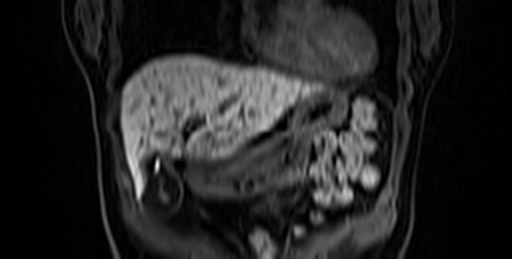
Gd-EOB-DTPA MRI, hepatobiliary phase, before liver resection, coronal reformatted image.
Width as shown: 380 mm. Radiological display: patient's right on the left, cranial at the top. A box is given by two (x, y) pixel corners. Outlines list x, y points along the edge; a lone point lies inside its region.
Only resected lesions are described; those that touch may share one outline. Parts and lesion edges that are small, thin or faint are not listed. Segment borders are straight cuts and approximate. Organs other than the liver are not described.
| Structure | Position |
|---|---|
| segment II | outline (214, 62) (223, 62) (225, 66) (261, 66) (263, 70) (276, 70) (279, 74) (288, 74) (291, 78) (310, 78) (312, 82) (322, 82) (323, 89) (318, 94) (298, 98) (280, 114) (200, 114) (206, 105) (208, 91) (212, 85) |
| segment III | outline (206, 115) (279, 115) (279, 118) (264, 131) (256, 131) (254, 135) (244, 139) (241, 146) (231, 155) (202, 155) (200, 151) (192, 155) (188, 140) (199, 127) (206, 126) |
| segment IV | outline (188, 54) (213, 62) (205, 105) (199, 114) (185, 120) (176, 143) (149, 147) (137, 157) (135, 167) (147, 183) (135, 188) (122, 130) (122, 91) (148, 62) (186, 58) |
No lesion that was later resected is cut by this slice.